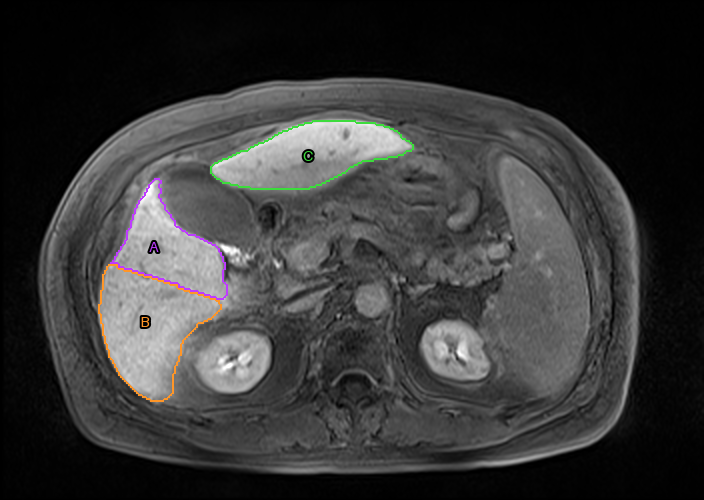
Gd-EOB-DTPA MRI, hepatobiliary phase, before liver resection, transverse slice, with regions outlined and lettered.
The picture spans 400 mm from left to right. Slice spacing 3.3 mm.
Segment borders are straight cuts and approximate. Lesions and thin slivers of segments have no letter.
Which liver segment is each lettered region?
A: S5
B: S6
C: S3